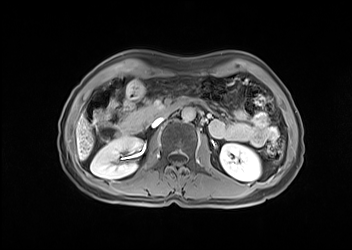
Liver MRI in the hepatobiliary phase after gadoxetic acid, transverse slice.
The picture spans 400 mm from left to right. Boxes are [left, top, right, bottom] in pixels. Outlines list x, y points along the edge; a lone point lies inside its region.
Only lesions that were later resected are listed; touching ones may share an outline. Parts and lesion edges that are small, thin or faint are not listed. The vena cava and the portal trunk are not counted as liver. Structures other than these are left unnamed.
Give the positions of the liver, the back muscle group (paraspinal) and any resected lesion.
The liver lies at [76, 114, 94, 160]. The right back muscle group (paraspinal) lies at [110, 173, 174, 197]. The left back muscle group (paraspinal) is seen at [181, 176, 247, 198].